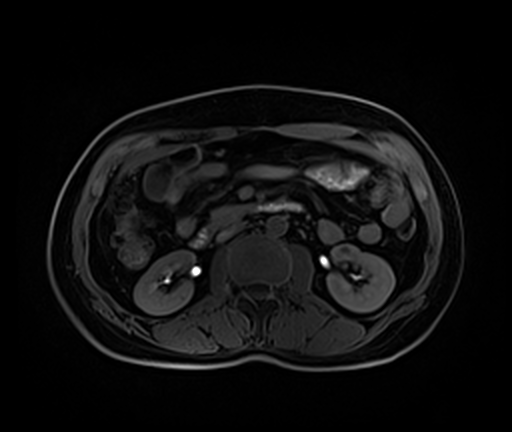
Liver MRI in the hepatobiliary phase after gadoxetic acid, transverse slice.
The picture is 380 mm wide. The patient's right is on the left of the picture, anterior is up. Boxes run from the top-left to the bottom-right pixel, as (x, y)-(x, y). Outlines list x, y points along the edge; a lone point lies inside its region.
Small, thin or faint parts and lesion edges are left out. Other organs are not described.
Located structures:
- Right paraspinal muscle group (erector spinae): outline (226, 308) (241, 310) (249, 320) (249, 327) (237, 347) (222, 345) (205, 327) (201, 331) (213, 340) (217, 349) (174, 347) (152, 333) (156, 324)
- Left paraspinal muscle group (erector spinae): outline (308, 308) (321, 310) (334, 318) (347, 318) (357, 322) (365, 333) (353, 345) (339, 351) (310, 351) (305, 345) (282, 347) (272, 335) (274, 318) (282, 310)